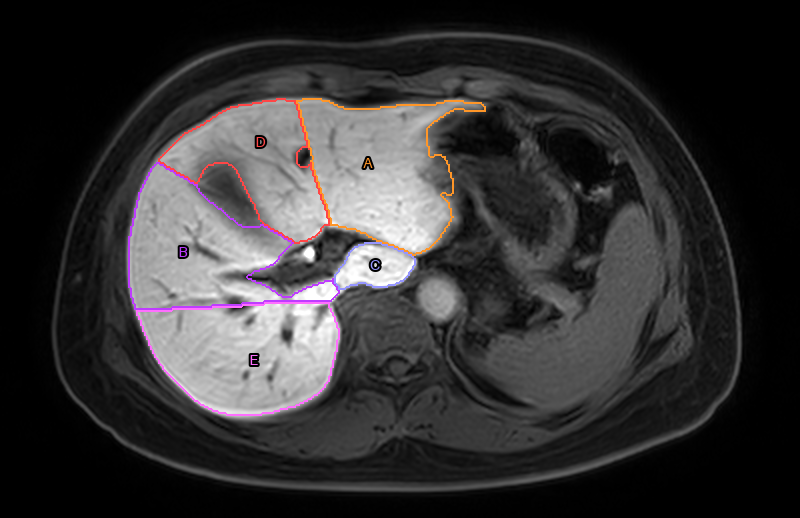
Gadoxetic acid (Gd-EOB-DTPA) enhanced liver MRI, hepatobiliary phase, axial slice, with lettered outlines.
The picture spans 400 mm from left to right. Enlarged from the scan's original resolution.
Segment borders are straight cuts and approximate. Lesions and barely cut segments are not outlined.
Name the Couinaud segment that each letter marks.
A: segment III
B: segment V
C: segment I
D: segment IV
E: segment VI